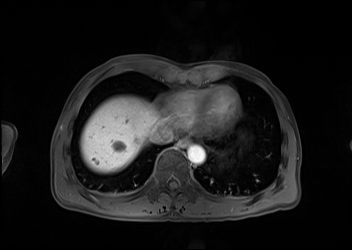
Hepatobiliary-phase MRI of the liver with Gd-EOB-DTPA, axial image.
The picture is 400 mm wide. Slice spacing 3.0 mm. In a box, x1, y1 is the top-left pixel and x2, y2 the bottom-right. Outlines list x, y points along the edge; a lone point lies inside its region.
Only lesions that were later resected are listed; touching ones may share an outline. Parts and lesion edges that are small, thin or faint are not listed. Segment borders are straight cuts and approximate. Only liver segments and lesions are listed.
Segment IV: outline 128,96 142,99 155,111 157,122 155,127 148,134 102,105 103,103 114,97. Segment VII: outline 140,144 141,144 141,145 134,156 127,163 117,169 101,172 93,169 86,162 88,160. Segment VIII: outline 101,105 147,134 147,136 139,144 85,160 81,148 83,131 90,117.
No resected lesion lies on this slice.